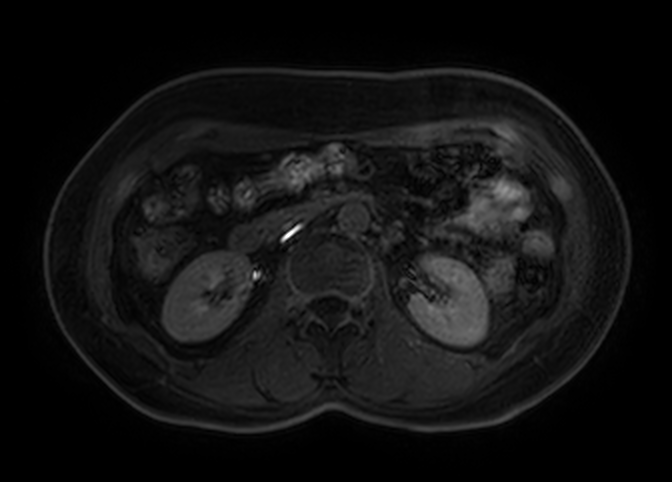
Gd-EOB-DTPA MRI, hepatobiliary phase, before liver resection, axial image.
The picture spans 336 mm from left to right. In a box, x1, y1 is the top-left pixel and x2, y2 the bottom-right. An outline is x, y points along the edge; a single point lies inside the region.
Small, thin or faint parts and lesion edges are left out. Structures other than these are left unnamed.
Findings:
- Right paraspinal muscle group: outline 258,342 307,342 321,354 327,371 311,376 315,389 307,397 261,407 214,401 194,391 194,378 202,370
- Left paraspinal muscle group: outline 384,338 469,362 473,385 453,399 437,403 408,403 401,397 386,403 366,397 351,379 344,377 344,352 352,342